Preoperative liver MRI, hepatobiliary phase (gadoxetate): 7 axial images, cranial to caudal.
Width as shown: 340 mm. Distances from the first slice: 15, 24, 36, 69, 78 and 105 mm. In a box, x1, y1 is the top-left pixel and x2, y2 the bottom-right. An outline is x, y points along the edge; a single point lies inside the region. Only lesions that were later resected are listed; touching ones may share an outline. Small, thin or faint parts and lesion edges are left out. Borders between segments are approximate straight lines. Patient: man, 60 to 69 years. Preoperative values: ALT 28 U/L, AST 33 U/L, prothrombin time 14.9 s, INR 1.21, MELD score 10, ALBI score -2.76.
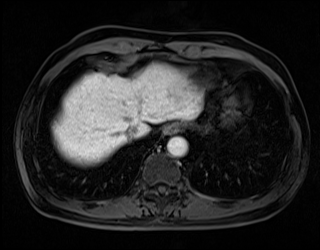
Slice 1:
Shows Couinaud segments I, II, IV, VII and VIII.
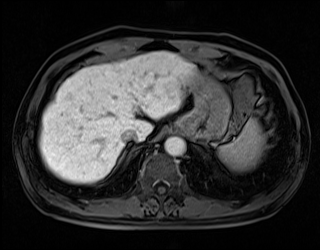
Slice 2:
Shows Couinaud segments I, II, IV, VII and VIII. Liver lesion at x1=66 y1=93 x2=73 y2=101, lying in Couinaud segment VIII, measuring 10 mm on this slice.
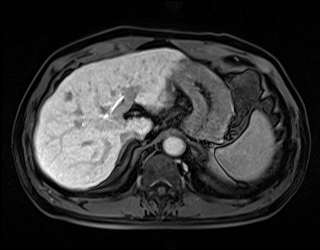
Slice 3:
Shows Couinaud segments I, II, IV, VII and VIII. Liver lesion at x1=64 y1=91 x2=73 y2=102, lying in Couinaud segment VIII, measuring 14 mm on this slice, hypointense relative to the liver.
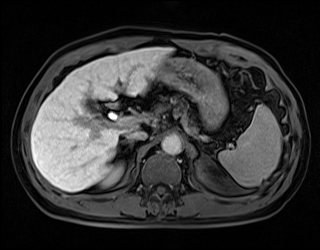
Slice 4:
Shows Couinaud segments III, IV, V and VI.
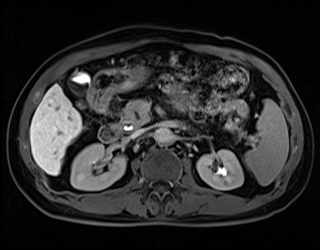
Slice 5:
Shows Couinaud segments V and VI.
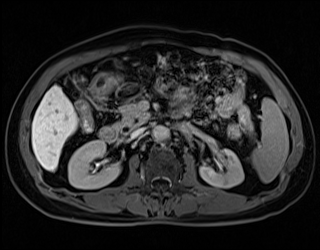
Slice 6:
Shows Couinaud segments V and VI.
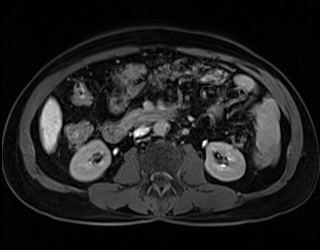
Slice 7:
Shows the liver.
Impression: liver lesion in Couinaud segment VIII, up to 14 mm across; later resected. Pathology result on record: hepatocellular carcinoma. Pathology of the surrounding liver: fibrosis or cirrhosis.
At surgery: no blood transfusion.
Outcome: no grade B/C post-hepatectomy liver failure.